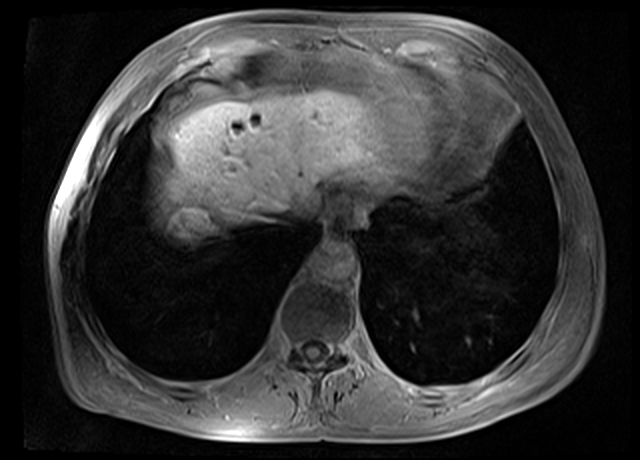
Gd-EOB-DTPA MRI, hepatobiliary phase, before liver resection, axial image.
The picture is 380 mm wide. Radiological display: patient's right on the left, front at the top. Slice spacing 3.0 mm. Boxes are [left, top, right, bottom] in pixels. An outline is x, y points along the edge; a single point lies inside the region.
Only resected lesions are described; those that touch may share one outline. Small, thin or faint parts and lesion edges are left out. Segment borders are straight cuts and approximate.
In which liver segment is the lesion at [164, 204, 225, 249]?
Segment 7.
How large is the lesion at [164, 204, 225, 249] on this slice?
About 38 mm.
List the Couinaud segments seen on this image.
Segments 2, 4, 7 and 8.
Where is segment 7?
Outline 164,190 218,206 257,212 257,215 237,223 226,221 223,231 215,237 204,237 193,249 176,249 166,243 166,224 158,217 160,196.
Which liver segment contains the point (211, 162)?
Segment 8.